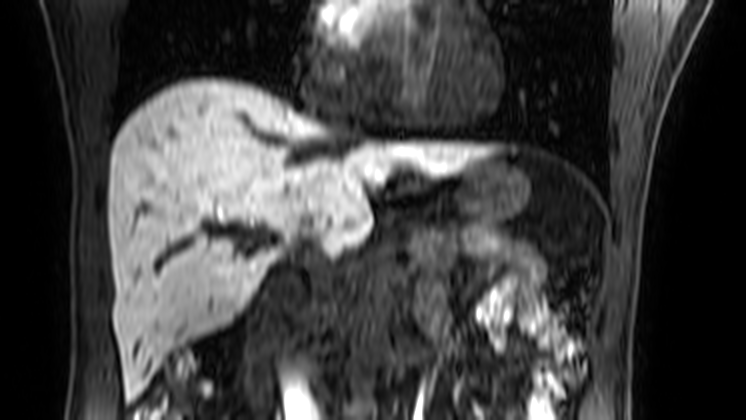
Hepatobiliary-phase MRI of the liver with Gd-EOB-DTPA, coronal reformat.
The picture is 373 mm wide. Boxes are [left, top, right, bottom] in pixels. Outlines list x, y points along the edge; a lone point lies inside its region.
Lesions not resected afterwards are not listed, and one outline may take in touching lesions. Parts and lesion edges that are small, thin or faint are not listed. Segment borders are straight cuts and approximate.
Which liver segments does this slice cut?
Couinaud segments I, II, IV, V and VIII.
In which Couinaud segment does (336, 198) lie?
Couinaud segment I.
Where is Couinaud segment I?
Outline 341,152 358,152 365,165 373,222 365,242 354,251 325,255 324,247 306,246 320,244 320,239 297,235 294,227 286,227 286,217 304,185 330,156.
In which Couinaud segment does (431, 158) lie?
Couinaud segment II.
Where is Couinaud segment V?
[108, 212, 279, 399].